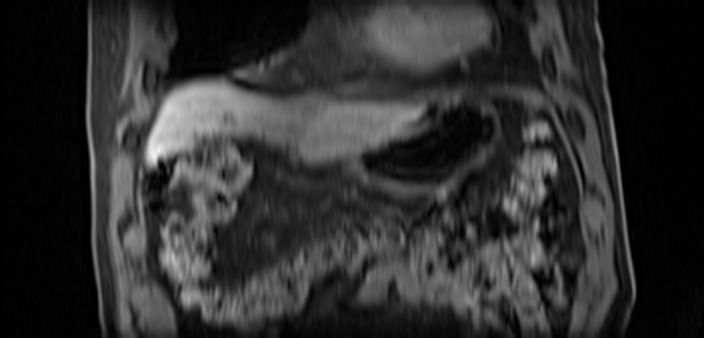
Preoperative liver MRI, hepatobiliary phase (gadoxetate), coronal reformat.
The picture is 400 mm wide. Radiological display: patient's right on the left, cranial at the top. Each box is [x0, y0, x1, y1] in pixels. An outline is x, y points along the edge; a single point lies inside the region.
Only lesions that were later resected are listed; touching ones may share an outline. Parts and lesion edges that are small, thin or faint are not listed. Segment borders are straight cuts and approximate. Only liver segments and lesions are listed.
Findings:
- Segment 2: [296, 100, 423, 137]
- Segment 3: [296, 137, 371, 163]
- Segment 4: [144, 79, 317, 158]